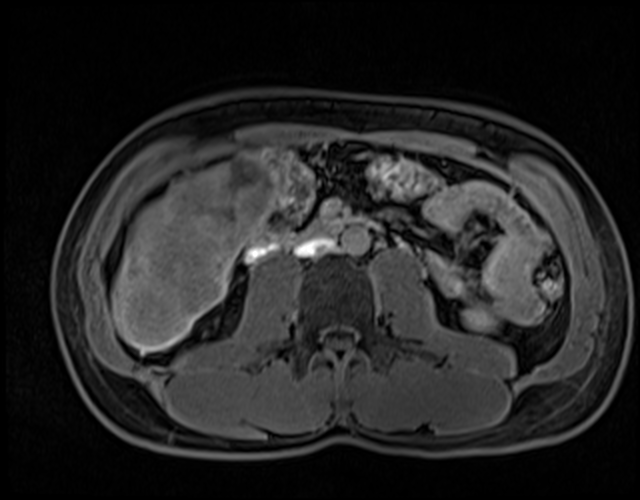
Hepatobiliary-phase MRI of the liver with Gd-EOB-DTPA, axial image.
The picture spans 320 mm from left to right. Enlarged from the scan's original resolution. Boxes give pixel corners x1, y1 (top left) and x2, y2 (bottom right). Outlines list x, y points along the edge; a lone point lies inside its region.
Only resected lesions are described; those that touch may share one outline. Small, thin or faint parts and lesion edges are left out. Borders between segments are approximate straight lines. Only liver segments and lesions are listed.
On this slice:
- Segment V (right anterior section, inferior): x1=118 y1=152 x2=281 y2=285
- Segment VI (right posterior section, inferior): x1=114 y1=286 x2=225 y2=351
- Lesion: x1=114 y1=152 x2=281 y2=347; located in segment V, extending into segment VI; 117 mm across on this slice